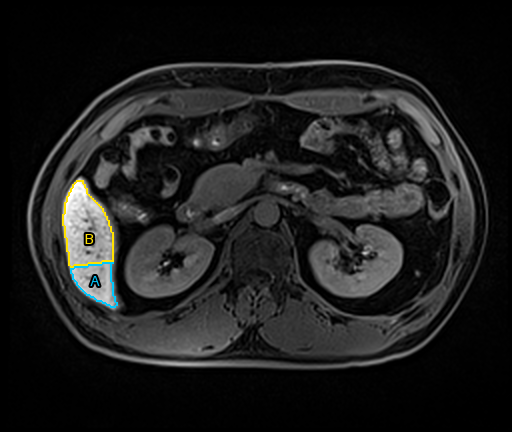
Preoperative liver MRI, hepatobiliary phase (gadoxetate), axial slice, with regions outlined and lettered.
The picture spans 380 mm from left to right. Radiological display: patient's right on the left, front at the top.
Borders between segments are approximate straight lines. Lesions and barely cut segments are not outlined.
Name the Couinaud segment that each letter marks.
A: segment 6
B: segment 5